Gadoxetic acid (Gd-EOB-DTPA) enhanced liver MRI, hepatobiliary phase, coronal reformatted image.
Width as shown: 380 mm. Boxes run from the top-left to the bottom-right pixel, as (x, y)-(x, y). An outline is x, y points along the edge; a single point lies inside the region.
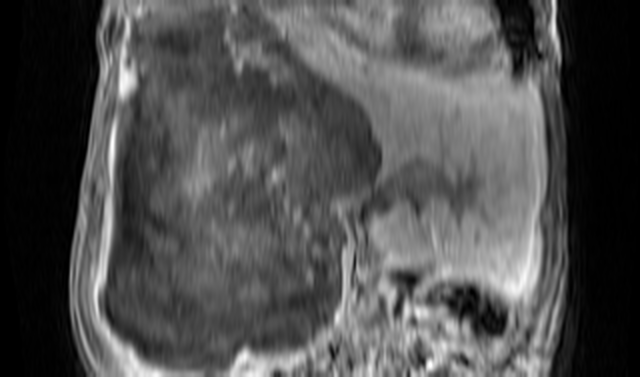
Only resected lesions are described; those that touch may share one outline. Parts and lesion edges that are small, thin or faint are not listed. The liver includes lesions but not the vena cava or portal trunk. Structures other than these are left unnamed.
The liver lies at (92, 0)-(549, 376). The lesion occupies (96, 0)-(389, 376), longest diameter 241 mm here.